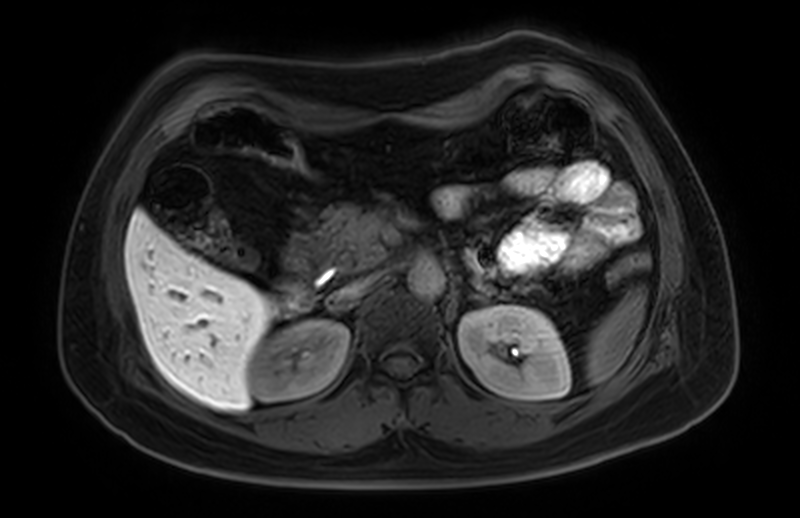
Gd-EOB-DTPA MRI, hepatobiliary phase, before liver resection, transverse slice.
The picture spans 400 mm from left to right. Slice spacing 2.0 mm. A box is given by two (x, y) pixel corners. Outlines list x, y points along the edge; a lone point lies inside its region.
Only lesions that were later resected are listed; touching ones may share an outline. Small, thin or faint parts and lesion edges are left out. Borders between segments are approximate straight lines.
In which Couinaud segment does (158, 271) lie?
Segment V (right anterior section, inferior).
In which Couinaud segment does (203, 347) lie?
Segment VI (right posterior section, inferior).
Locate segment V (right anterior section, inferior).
Outline (134, 212) (143, 212) (186, 254) (251, 286) (263, 303) (174, 299) (136, 305) (124, 263) (124, 244).
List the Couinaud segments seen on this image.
Segments V and VI.